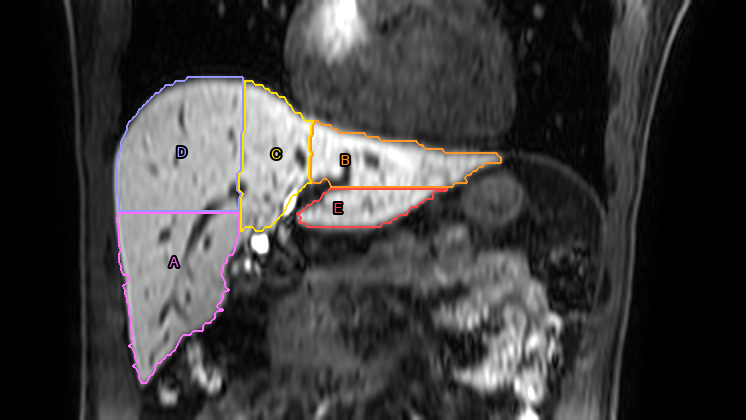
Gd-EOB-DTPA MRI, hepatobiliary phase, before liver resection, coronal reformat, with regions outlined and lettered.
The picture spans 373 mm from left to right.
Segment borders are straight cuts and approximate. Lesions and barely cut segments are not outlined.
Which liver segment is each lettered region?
A: segment V
B: segment II
C: segment IV
D: segment VIII
E: segment III